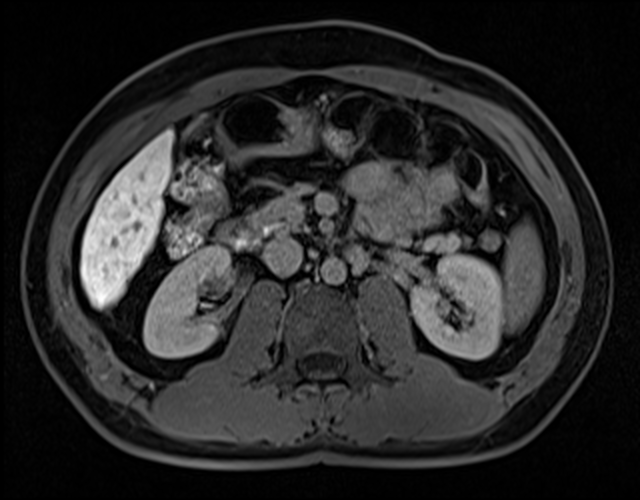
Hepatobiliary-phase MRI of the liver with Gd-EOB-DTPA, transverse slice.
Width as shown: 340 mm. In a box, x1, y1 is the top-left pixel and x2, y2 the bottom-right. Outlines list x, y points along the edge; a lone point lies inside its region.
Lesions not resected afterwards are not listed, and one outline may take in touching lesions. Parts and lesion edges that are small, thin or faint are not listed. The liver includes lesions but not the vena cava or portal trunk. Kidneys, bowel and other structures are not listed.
Liver: x1=82 y1=132 x2=173 y2=305. Spleen: x1=506 y1=228 x2=541 y2=327. The right paraspinal musculature lies at x1=154 y1=378 x2=313 y2=443. Left paraspinal musculature: x1=332 y1=380 x2=501 y2=443.
No resected lesion lies on this slice.